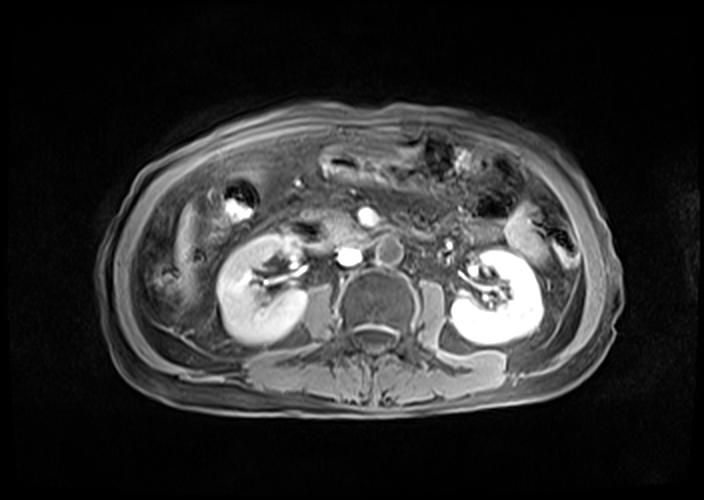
Gadoxetic acid (Gd-EOB-DTPA) enhanced liver MRI, hepatobiliary phase, axial image.
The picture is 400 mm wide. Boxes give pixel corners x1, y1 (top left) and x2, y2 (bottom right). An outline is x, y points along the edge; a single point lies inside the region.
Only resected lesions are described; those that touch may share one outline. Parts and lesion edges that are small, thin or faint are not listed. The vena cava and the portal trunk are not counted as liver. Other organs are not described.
{"liver": "outline 188,202 191,202 195,208 193,212 193,241 191,242 191,269 195,280 195,293 186,293 184,291 180,279 180,270 176,269 176,234", "right paraspinal muscle group (erector spinae)": "outline 308,364 361,368 363,389 359,399 338,399 307,389 264,389 252,381 256,370", "left paraspinal muscle group (erector spinae)": "outline 390,364 408,372 435,370 452,378 470,374 505,374 505,377 497,387 484,387 455,399 434,395 429,399 400,403 378,385 378,372"}